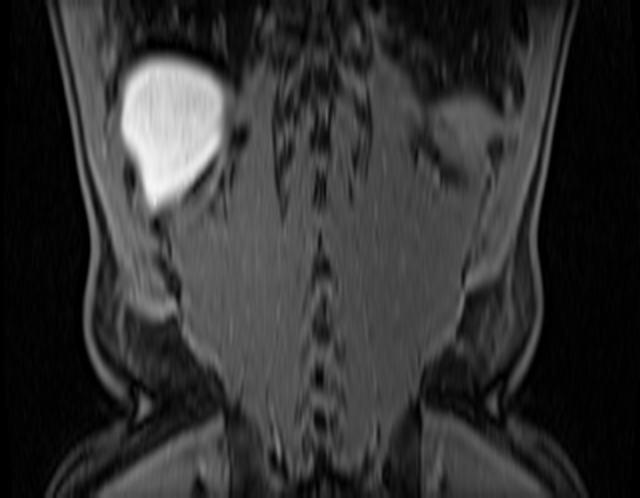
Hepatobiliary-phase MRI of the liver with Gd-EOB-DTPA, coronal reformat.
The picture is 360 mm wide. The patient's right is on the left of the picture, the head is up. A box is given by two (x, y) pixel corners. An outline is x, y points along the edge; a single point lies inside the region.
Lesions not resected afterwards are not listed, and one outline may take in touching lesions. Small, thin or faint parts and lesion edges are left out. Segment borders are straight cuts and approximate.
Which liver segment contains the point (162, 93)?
Segment VII.
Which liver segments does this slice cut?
Segments VI and VII.
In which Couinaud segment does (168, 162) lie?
Segment VI.